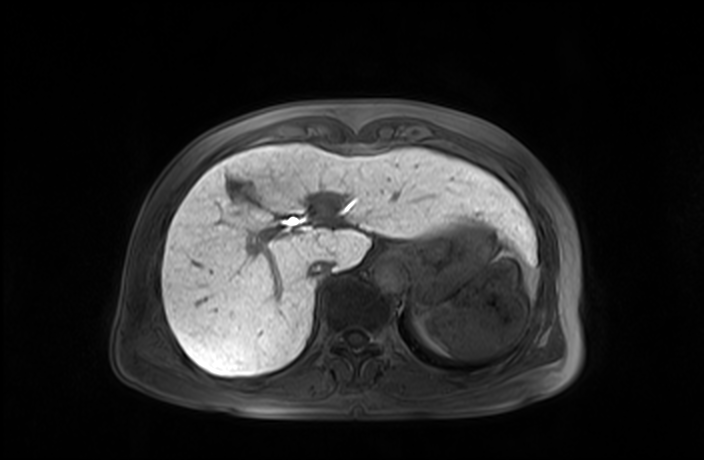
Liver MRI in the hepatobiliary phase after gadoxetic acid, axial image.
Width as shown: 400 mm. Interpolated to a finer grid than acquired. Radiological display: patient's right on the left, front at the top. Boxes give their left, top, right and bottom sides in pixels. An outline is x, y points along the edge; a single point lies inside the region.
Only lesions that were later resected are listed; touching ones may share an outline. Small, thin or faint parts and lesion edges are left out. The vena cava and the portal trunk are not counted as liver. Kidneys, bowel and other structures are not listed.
Liver: outline (288, 142) (336, 156) (411, 146) (485, 170) (523, 206) (537, 263) (528, 267) (518, 244) (481, 219) (380, 235) (348, 217) (343, 191) (320, 189) (301, 213) (273, 215) (294, 232) (351, 228) (371, 245) (341, 271) (329, 259) (309, 264) (311, 325) (291, 361) (253, 375) (206, 371) (166, 313) (172, 218) (226, 158). The spleen lies at left=424, top=262, right=523, bottom=357.
No lesion that was later resected is cut by this slice.